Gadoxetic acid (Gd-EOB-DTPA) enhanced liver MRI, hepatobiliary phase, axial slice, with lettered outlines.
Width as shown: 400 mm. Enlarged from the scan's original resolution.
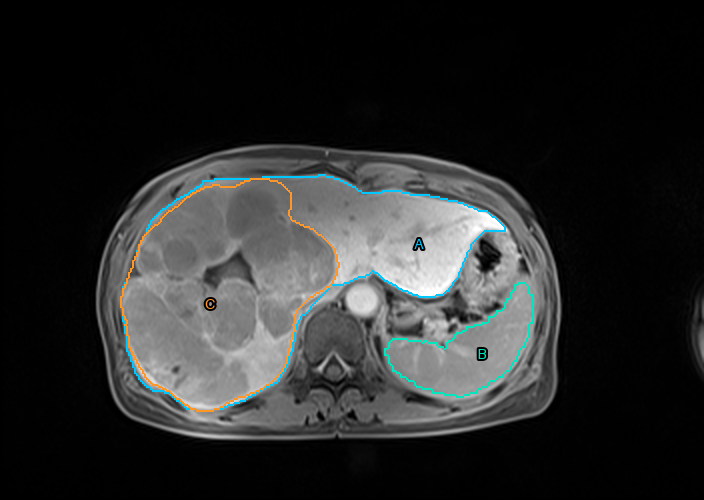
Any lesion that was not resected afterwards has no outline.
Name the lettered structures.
A: liver
B: spleen
C: lesion (later resected)